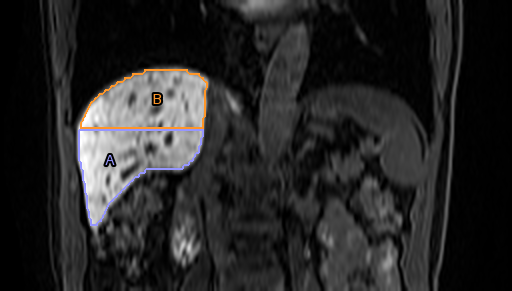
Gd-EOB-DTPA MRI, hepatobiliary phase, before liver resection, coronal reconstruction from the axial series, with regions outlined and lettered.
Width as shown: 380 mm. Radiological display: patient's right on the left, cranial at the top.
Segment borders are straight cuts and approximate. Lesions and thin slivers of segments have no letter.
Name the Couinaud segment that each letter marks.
A: S6
B: S7